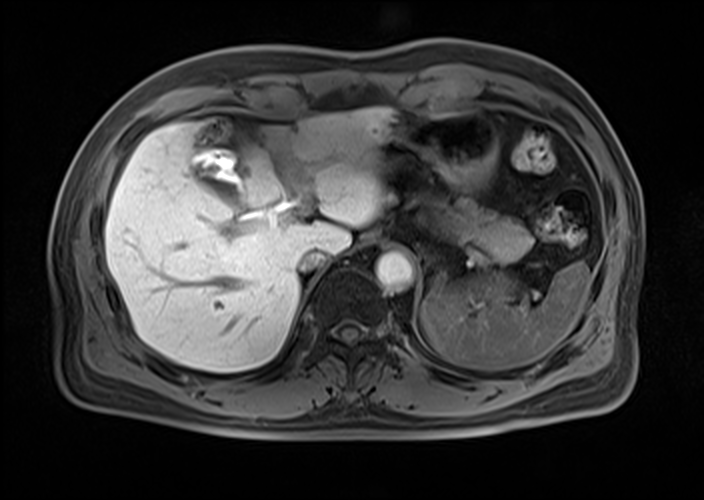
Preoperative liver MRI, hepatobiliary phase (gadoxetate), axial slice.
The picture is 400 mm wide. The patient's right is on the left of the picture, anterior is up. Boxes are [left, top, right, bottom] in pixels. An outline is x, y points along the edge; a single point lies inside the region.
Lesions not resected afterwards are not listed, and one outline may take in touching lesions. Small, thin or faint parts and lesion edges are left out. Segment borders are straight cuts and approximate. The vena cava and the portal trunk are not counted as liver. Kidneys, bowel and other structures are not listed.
The liver lies at outline 376,106 389,106 367,148 383,207 367,227 321,213 303,218 345,228 351,243 337,255 303,254 295,268 297,307 269,361 208,371 176,363 140,339 108,271 104,224 142,138 164,124 203,122 193,179 241,206 236,156 258,128 297,130 300,120 318,114. The spleen occupies outline 572,266 585,268 575,313 567,327 535,357 505,367 482,367 448,355 426,333 430,300 462,280 493,278 497,297 514,310 529,314 548,297 562,270.
This slice passes through no resected lesion.